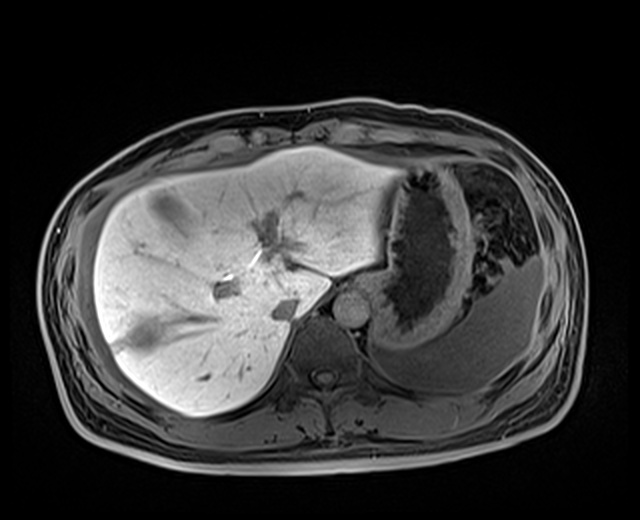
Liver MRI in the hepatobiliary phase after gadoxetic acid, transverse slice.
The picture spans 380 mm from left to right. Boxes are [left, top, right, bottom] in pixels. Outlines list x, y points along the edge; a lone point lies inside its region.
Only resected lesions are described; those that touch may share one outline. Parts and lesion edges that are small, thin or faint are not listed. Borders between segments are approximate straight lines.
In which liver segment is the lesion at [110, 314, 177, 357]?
S7, partly also S8.
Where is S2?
Outline 308,146 327,148 354,160 391,170 391,177 381,190 375,210 373,259 337,275 324,275 304,267 288,253 278,229 278,206 272,180 262,161 282,150.
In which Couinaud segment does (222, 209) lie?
S4.
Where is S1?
Outline 282,268 315,270 329,278 329,287 305,313 296,315 298,304 293,299 280,301 272,291 272,276.
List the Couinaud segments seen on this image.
S1, S2, S4, S7 and S8.
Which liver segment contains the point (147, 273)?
S8.